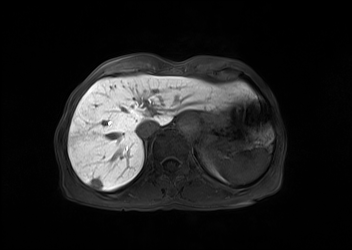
Liver MRI in the hepatobiliary phase after gadoxetic acid, axial slice.
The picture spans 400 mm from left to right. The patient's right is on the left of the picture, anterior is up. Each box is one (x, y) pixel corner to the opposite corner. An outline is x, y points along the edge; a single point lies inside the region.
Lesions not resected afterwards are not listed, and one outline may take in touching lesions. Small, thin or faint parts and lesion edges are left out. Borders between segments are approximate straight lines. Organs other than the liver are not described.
{"segment I (caudate lobe)": "outline 157,114 168,114 172,117 172,119 168,123 164,125 160,125 159,123 155,120 145,119 144,118 148,115 149,116 153,116", "segment II (left lateral section, superior)": "outline 151,75 190,77 203,80 211,84 227,84 233,81 243,81 252,88 256,98 250,101 238,101 230,107 222,110 184,109 174,114 156,112", "segment IV (left medial section)": "outline 140,75 150,75 154,102 154,112 144,117 90,88 95,82 105,77", "segment VII (right posterior section, superior)": "outline 131,133 137,133 142,140 143,146 142,167 133,178 123,186 113,190 97,190 78,177 70,162 68,142 98,139 99,137", "segment VIII (right anterior section, superior)": "outline 89,88 142,117 144,119 138,125 136,132 68,141 68,130 75,109", "lesion": "outline 93,177 99,178 102,182 102,186 101,186 100,187 94,187 93,186 90,185 90,180; lying in segment VII; longest diameter 16 mm here; darker than the surrounding parenchyma"}